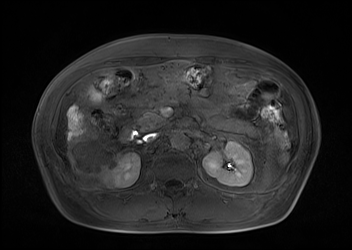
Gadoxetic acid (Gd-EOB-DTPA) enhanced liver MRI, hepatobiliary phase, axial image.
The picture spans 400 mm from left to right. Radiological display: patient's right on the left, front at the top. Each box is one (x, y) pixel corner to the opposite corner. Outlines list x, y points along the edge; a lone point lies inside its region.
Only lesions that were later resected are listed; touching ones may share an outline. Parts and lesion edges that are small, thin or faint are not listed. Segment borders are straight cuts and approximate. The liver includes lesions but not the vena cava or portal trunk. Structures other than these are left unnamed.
The liver lies at outline 74,104 79,108 79,112 82,115 81,125 86,132 106,145 115,155 116,164 110,173 93,185 88,185 78,176 72,166 72,162 68,154 68,138 70,136 68,134 67,112. The right back muscle group (paraspinal) occupies (96, 192) to (172, 220). Left back muscle group (paraspinal): (201, 206). The lesion is seen at (68, 136) to (116, 184), in segment VI, 59 mm across on this slice, hypointense to the surrounding liver.